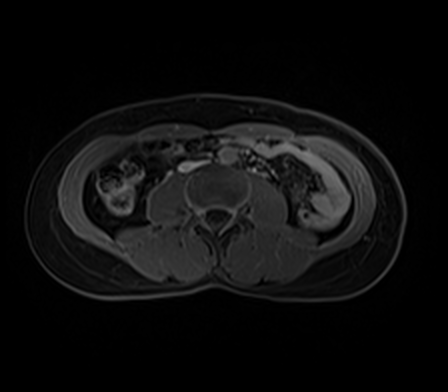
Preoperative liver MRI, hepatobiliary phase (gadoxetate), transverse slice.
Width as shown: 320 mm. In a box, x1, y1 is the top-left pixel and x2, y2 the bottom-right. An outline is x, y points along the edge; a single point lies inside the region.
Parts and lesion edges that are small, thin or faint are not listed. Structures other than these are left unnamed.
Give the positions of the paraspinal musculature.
Right paraspinal musculature: x1=126 y1=230 x2=207 y2=281. Left paraspinal musculature: x1=226 y1=232 x2=309 y2=281.